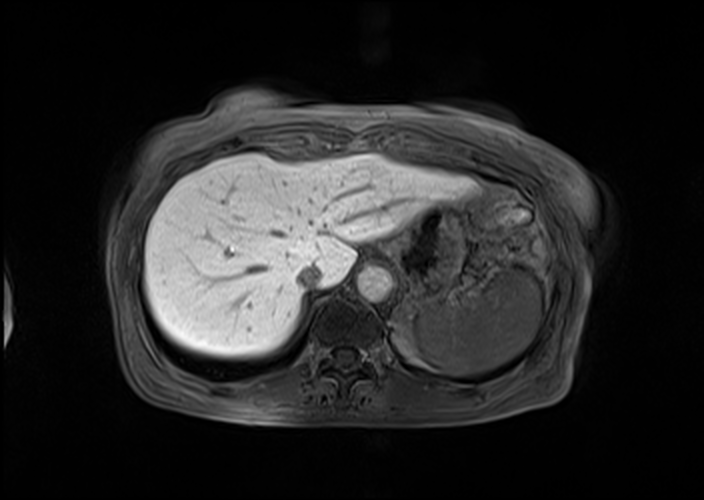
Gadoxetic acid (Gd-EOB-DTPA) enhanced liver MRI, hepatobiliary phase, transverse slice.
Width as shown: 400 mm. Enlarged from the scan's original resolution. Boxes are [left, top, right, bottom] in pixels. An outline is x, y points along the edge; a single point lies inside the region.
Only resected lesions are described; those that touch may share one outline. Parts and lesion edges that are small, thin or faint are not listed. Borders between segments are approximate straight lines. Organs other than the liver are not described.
Segment I is seen at outline 320,238 335,238 353,248 357,254 353,271 338,283 337,287 331,289 318,287 322,274 317,267 308,265 306,259 308,252 312,251. Segment II: [318, 156, 473, 247]. Segment IV: outline 234,156 269,156 270,160 278,162 323,162 317,241 307,252 307,257 214,163. Segment VII: [146, 266, 303, 353]. Segment VIII is seen at outline 212,162 307,260 305,269 174,267 144,263 146,232 168,190.
No resected lesion lies on this slice.